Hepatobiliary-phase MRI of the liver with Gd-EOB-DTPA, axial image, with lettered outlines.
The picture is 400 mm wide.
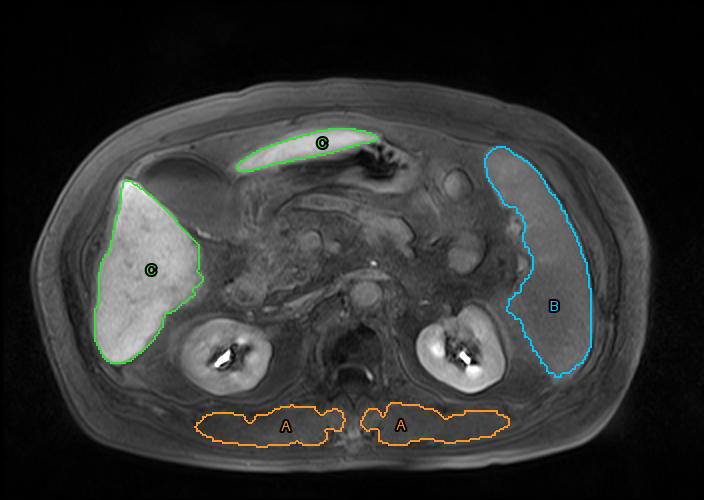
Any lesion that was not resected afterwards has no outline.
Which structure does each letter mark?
A: back muscle group (paraspinal)
B: spleen
C: liver